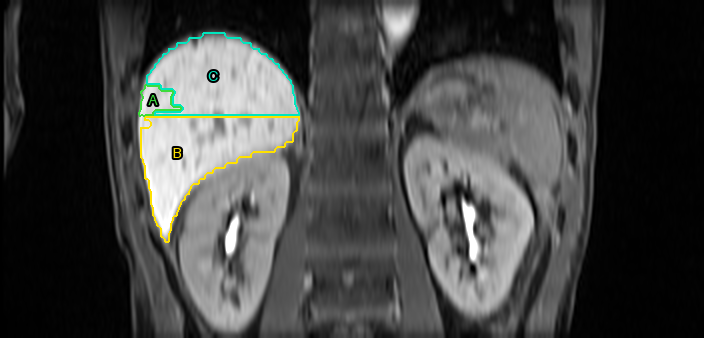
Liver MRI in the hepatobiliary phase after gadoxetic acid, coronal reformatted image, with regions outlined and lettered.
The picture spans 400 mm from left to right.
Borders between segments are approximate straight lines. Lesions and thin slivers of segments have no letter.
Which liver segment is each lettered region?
A: Couinaud segment VIII
B: Couinaud segment VI
C: Couinaud segment VII